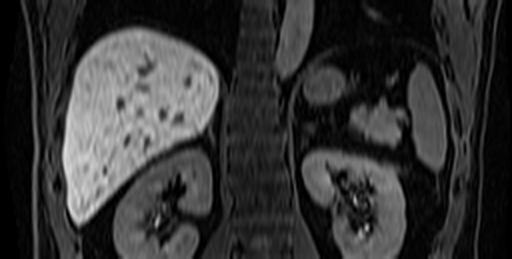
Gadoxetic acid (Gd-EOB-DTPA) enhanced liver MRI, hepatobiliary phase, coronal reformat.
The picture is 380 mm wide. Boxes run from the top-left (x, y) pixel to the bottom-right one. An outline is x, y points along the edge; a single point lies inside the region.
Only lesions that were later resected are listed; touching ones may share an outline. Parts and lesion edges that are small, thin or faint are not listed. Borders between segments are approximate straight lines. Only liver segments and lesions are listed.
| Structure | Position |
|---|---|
| Couinaud segment V | outline 71,97 123,97 123,108 131,110 127,120 108,129 101,142 103,146 109,146 111,152 107,156 125,180 80,226 68,209 64,168 66,118 |
| Couinaud segment VI | outline 124,97 215,97 215,104 198,133 160,149 123,177 108,156 110,146 102,142 108,130 123,125 132,112 124,108 |
| Couinaud segment VII | outline 123,28 150,28 152,32 164,32 174,40 182,40 191,49 197,49 215,69 217,95 122,96 126,91 122,86 128,83 128,69 116,59 116,45 110,37 |
| Couinaud segment VIII | outline 111,32 115,33 109,37 115,45 115,59 127,69 127,83 121,86 125,91 121,96 72,96 76,69 82,57 90,51 92,45 96,45 |